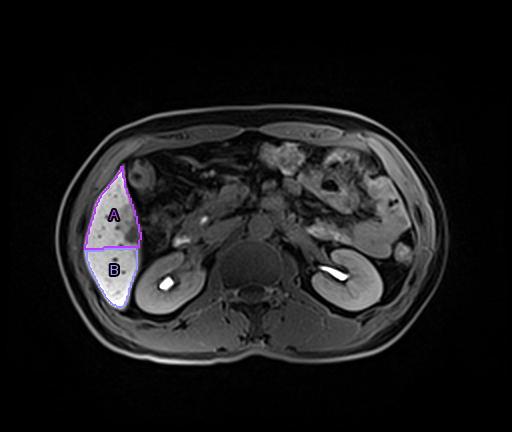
Liver MRI in the hepatobiliary phase after gadoxetic acid, transverse slice, with regions outlined and lettered.
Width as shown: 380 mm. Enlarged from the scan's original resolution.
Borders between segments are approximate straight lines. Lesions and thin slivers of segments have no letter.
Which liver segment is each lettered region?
A: segment V
B: segment VI